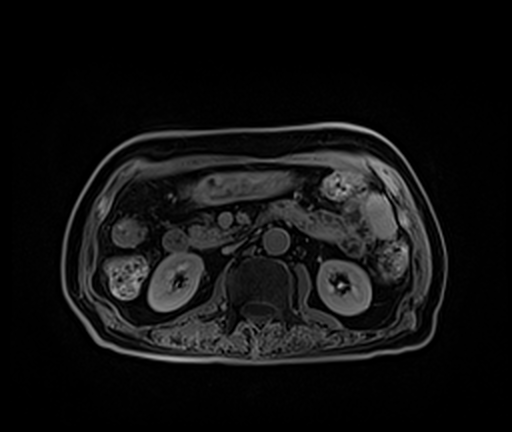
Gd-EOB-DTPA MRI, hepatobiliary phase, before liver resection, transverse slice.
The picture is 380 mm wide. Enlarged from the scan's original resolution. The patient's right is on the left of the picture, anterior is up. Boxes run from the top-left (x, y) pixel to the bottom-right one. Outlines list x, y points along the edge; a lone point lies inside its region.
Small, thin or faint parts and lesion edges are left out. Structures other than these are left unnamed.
Right paraspinal musculature: outline 192,318 198,322 207,322 213,318 226,336 234,332 243,332 247,347 243,351 216,353 200,351 195,347 156,347 146,339 148,332 175,328. The left paraspinal musculature lies at outline 292,324 317,326 328,332 357,332 361,339 351,347 330,347 321,351 264,351 262,346 266,338 276,328 287,328.